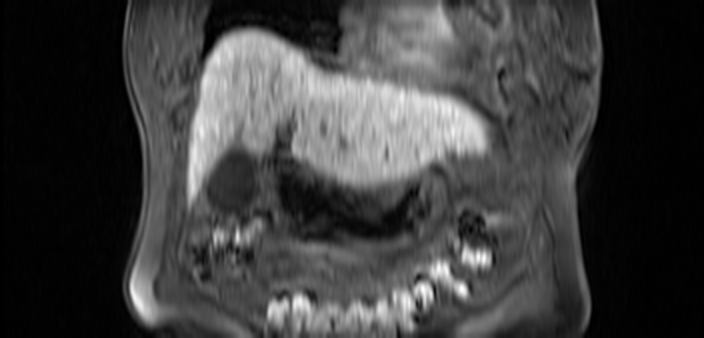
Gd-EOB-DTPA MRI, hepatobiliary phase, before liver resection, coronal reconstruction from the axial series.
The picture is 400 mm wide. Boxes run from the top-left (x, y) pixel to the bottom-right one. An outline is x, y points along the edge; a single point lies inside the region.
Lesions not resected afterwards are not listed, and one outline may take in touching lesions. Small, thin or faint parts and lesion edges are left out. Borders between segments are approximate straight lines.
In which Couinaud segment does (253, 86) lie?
Segment IV.
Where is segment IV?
Outline 237,32 264,32 267,37 276,37 323,78 281,128 276,142 270,142 262,152 231,147 204,179 195,179 192,138 196,135 200,80 216,48.
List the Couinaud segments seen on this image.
Segments II, III and IV.
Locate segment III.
Outline 297,111 486,111 493,130 487,133 491,141 485,151 475,152 473,157 431,163 409,173 400,184 355,189 352,184 339,184 337,179 325,179 322,173 303,168 292,157.
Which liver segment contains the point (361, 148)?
Segment III.
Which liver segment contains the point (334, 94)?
Segment II.